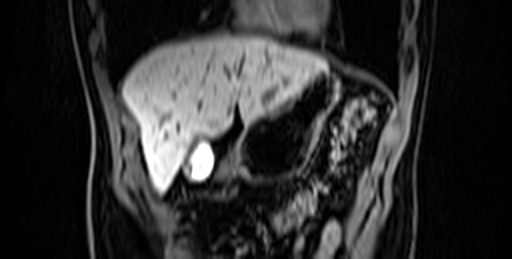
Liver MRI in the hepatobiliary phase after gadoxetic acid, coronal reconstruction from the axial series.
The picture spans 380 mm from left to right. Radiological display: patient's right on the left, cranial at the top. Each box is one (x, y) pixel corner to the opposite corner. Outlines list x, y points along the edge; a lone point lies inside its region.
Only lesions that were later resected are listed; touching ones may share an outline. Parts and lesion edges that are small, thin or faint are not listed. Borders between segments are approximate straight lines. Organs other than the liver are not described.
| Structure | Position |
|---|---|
| Couinaud segment II | (258, 56) |
| Couinaud segment III | (258, 95) |
| Couinaud segment IV | (212, 85) |
| Couinaud segment V | (164, 139) |
| Couinaud segment VIII | (160, 76) |
This slice passes through no resected lesion.